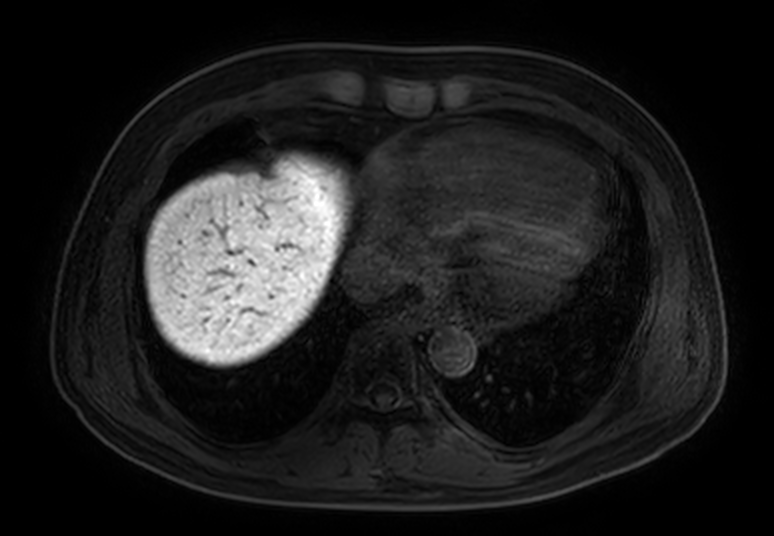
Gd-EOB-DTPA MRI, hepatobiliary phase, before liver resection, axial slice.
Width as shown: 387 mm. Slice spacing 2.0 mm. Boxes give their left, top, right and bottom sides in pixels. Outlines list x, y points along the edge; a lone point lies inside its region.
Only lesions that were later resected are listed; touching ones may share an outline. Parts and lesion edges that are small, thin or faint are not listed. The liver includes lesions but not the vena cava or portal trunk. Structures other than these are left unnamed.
The liver is seen at outline (284, 150) (286, 154) (307, 152) (337, 162) (349, 178) (349, 215) (343, 222) (343, 239) (327, 272) (323, 291) (283, 339) (249, 359) (212, 363) (178, 351) (154, 325) (144, 285) (144, 250) (154, 218) (158, 219) (174, 192) (204, 172) (234, 162) (261, 164) (274, 152).
No resected lesion lies on this slice.